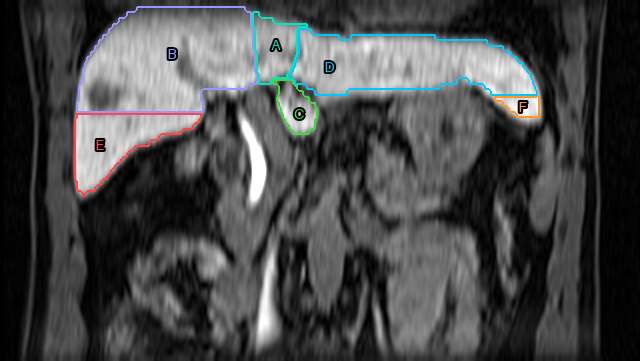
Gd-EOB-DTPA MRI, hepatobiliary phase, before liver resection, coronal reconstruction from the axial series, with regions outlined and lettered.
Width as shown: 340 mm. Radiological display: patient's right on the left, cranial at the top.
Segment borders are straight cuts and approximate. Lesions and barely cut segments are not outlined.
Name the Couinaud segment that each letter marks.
A: segment IV (left medial section)
B: segment VIII (right anterior section, superior)
C: segment I (caudate lobe)
D: segment II (left lateral section, superior)
E: segment V (right anterior section, inferior)
F: segment III (left lateral section, inferior)